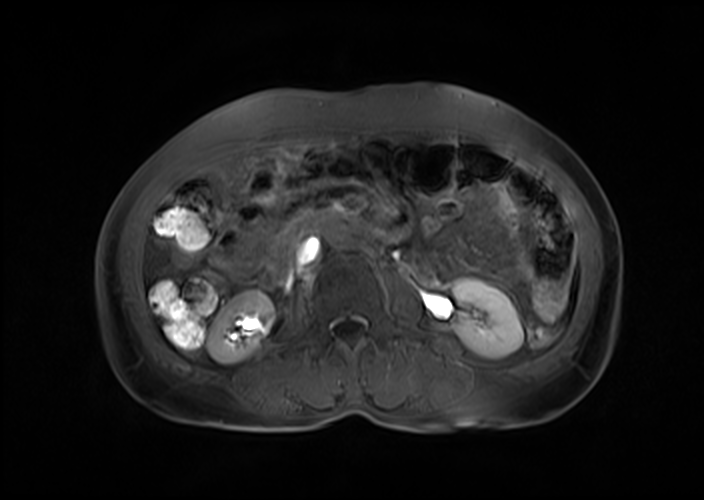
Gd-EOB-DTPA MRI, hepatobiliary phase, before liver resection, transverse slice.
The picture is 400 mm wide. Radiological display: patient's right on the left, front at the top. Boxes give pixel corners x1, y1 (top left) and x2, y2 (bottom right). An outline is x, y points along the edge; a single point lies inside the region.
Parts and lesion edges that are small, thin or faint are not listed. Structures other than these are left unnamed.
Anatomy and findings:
- Right paraspinal muscle group: x1=234 y1=354 x2=347 y2=409
- Left paraspinal muscle group: (420, 376)